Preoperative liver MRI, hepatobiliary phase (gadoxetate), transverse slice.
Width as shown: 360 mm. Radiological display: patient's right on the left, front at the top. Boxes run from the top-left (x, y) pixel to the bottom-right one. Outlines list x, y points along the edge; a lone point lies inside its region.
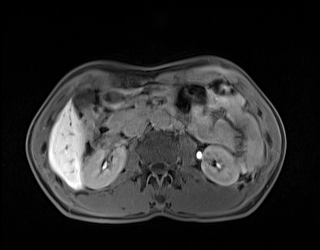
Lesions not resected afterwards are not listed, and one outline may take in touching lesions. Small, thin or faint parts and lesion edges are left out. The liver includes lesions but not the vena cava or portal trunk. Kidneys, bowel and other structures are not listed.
The liver lies at (47, 98) to (85, 190). The right paraspinal musculature is seen at (77, 182) to (154, 214). The left paraspinal musculature occupies (163, 180) to (239, 213).